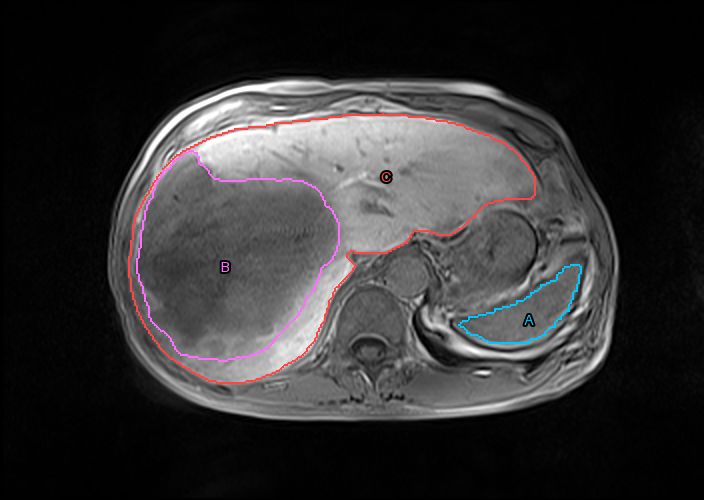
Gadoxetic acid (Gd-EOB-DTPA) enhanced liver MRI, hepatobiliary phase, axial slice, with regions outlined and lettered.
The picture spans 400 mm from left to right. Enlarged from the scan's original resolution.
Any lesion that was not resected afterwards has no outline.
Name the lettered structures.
A: spleen
B: hepatic lesion (later resected)
C: liver